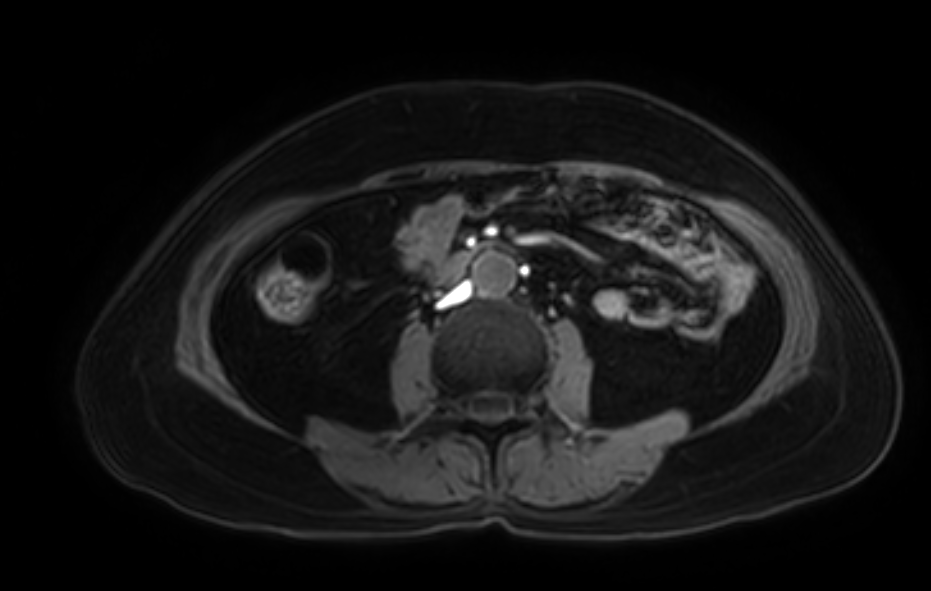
Gadoxetic acid (Gd-EOB-DTPA) enhanced liver MRI, hepatobiliary phase, axial slice.
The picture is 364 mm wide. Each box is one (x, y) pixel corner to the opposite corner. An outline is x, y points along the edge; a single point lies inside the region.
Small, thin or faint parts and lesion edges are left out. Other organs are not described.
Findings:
- Right paraspinal musculature: (320, 436) to (482, 504)
- Left paraspinal musculature: (505, 431) to (660, 505)